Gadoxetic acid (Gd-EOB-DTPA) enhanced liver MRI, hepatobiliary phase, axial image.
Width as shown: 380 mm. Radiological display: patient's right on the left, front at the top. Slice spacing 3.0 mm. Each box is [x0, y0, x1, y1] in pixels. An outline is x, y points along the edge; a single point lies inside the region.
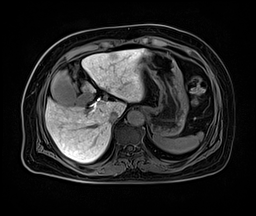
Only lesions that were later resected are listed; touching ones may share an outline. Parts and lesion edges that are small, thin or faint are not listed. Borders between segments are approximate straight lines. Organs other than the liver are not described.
{"S1": "outline 108,101 120,101 125,103 126,105 122,113 119,115 114,111 109,112 104,107 104,104", "S3": "outline 133,49 144,49 145,51 145,53 143,53 138,59 138,71 142,85 142,96 137,101 127,101 111,93 106,88 100,86 82,65 83,59 94,54 111,53", "S4": "(88, 87)", "S5": "outline 49,99 55,104 65,108 82,108 86,114 93,112 100,106 102,106 109,113 108,120 51,135 47,127 45,117 47,103", "S6": "outline 107,121 110,124 110,135 108,142 104,150 91,161 82,162 69,157 61,151 52,136", "hepatic lesion": "outline 112,53 117,53 118,54 118,57 116,59 112,60 109,57 109,54 111,54; located in S3; longest diameter 15 mm here; hypointense to the surrounding liver"}